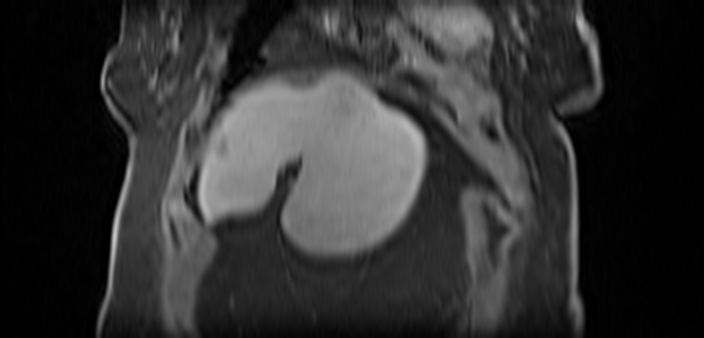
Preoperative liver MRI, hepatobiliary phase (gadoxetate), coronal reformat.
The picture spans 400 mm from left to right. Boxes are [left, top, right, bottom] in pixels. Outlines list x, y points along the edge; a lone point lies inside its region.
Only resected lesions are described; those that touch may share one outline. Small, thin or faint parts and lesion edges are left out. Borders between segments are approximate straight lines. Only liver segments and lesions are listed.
Segment II (left lateral section, superior) is seen at outline 330,69 348,74 383,106 406,116 414,126 417,122 427,138 423,146 428,153 306,152 297,147 296,138 330,114. Segment III (left lateral section, inferior) is seen at outline 305,153 426,153 427,167 405,220 377,244 375,252 300,252 286,236 282,212 304,167. Segment IV (left medial section) lies at outline 327,69 329,114 295,138 303,157 281,165 264,205 227,210 212,226 212,191 200,175 214,122 230,114 226,107 241,90 258,90 275,74 292,74 302,90. Segment V (right anterior section, inferior): outline 200,185 202,185 205,190 210,190 211,191 211,226 210,223 206,220 206,217 204,215 204,212 202,209 202,202 200,199.